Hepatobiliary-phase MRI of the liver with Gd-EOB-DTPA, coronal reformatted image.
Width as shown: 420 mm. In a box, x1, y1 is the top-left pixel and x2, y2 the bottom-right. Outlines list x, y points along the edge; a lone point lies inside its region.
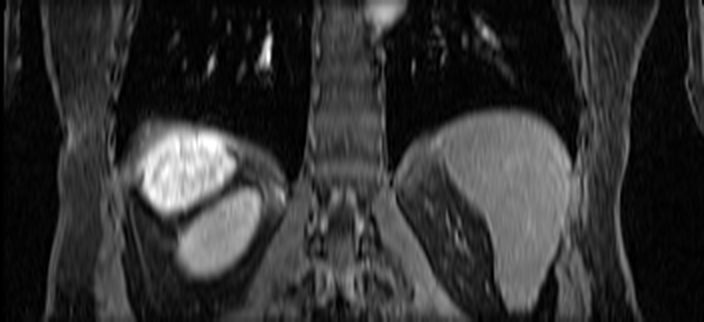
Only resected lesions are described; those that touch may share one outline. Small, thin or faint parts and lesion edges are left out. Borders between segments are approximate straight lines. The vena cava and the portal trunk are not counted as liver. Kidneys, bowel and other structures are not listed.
The liver lies at outline 167,126 204,126 207,131 216,131 229,142 225,147 227,154 237,162 231,179 214,195 203,195 188,210 181,210 179,215 160,215 158,210 153,210 152,202 140,189 142,182 134,179 138,157 150,149 153,141 170,134. The spleen occupies outline 473,116 526,116 544,126 557,147 561,184 555,230 537,273 533,288 537,295 522,311 511,311 506,305 498,247 488,217 454,184 446,169 446,137 461,121 470,121.
No lesion that was later resected is cut by this slice.